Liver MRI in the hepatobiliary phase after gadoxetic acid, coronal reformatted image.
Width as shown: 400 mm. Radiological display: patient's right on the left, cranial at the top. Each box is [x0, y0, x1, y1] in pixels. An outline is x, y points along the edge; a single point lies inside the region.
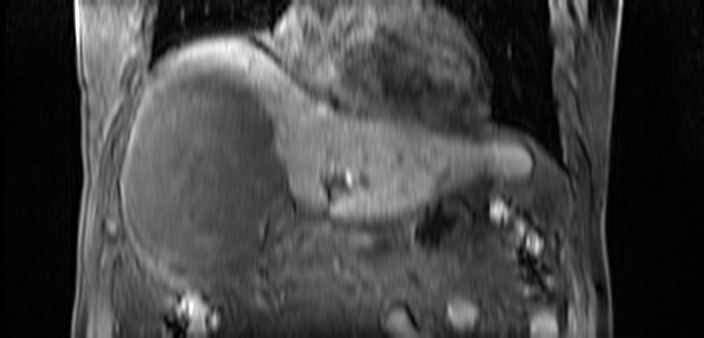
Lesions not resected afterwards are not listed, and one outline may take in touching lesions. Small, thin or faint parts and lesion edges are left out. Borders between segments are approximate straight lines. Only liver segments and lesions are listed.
Segment II: outline 339,116 394,121 397,127 422,127 443,137 462,137 465,143 515,143 527,154 529,167 524,173 475,173 472,179 349,179 340,173 350,138. Segment III lies at outline 350,180 459,180 459,183 443,184 414,210 401,210 398,216 355,221 353,216 330,215 330,207 350,188. Segment IV is seen at outline 286,74 297,90 305,91 305,100 320,106 323,111 333,112 349,138 339,173 329,173 321,180 325,196 322,205 309,205 306,200 297,200 294,194 290,200 286,199. Segment V is seen at outline 121,179 285,180 285,199 291,209 271,212 263,223 267,230 261,252 231,270 258,285 261,294 225,295 222,289 167,284 162,278 166,270 152,258 143,258 142,249 128,236. Segment VIII: outline 191,37 248,37 257,43 267,58 274,58 285,70 285,179 122,178 130,128 136,120 134,107 140,104 154,64 170,48 178,48 181,42 188,42. The focal liver lesion lies at outline 189,58 236,63 243,83 257,85 291,175 285,204 261,223 263,246 245,252 230,279 167,279 126,220 138,122 166,88 162,70, located in segments V and VIII, longest diameter 129 mm here, darker than the surrounding parenchyma.